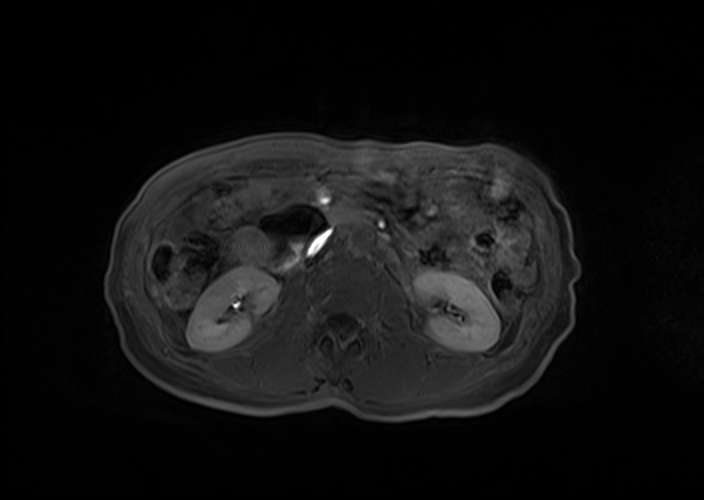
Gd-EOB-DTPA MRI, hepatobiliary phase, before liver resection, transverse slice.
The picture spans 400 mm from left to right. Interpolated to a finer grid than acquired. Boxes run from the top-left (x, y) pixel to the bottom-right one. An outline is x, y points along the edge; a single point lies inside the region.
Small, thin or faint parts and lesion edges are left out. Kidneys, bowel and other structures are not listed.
The right paraspinal muscle group (erector spinae) lies at (285, 366). The left paraspinal muscle group (erector spinae) is seen at (392, 374).